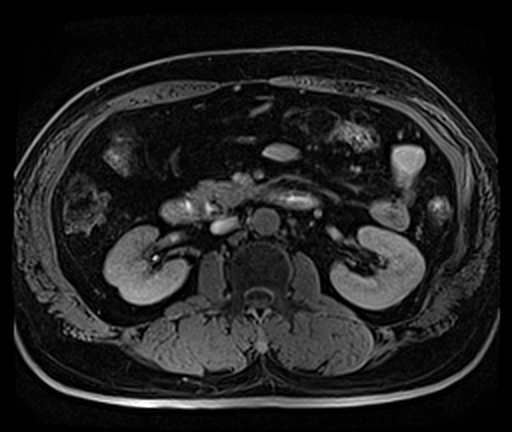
Preoperative liver MRI, hepatobiliary phase (gadoxetate), axial image.
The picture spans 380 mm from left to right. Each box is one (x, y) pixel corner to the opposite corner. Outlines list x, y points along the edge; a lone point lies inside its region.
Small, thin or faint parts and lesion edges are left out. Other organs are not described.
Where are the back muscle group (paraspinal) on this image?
The right back muscle group (paraspinal) is seen at (144, 314) to (253, 373). Left back muscle group (paraspinal): (264, 314) to (373, 375).